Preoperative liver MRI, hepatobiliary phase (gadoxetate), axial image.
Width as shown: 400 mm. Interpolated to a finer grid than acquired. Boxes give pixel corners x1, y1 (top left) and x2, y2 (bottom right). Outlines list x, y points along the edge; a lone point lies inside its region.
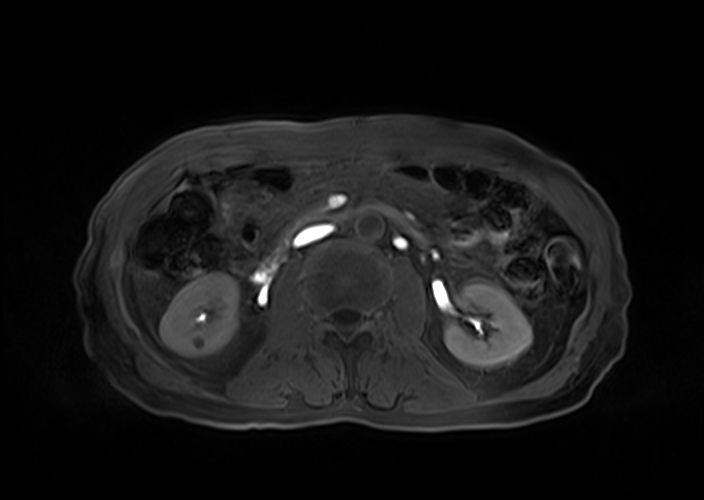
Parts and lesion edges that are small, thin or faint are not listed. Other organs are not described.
{"right paraspinal muscle group": "(320, 381)", "left paraspinal muscle group": "(385, 377)"}